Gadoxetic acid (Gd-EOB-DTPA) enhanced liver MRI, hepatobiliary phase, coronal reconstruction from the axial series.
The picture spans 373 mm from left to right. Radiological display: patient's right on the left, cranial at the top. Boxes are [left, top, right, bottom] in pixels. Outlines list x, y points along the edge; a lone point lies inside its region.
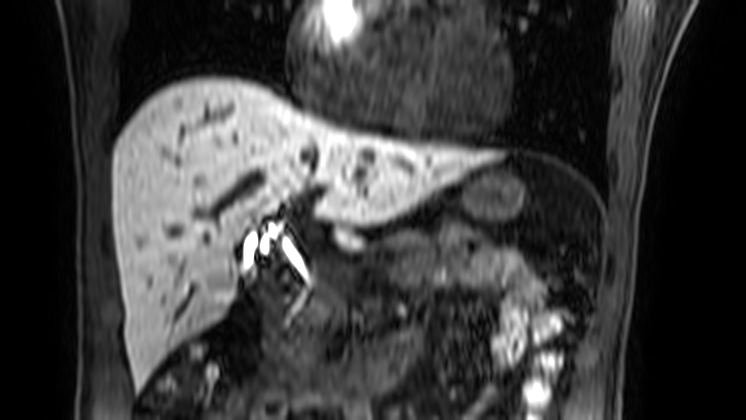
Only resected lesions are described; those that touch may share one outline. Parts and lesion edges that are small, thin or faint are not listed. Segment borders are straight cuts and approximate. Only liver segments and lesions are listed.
Couinaud segment I occupies outline 337,228 346,228 349,232 356,232 359,238 365,241 363,250 341,251 338,246 338,241 334,238 334,233. Couinaud segment II lies at outline 314,120 324,120 339,132 374,132 387,140 440,140 443,148 502,148 503,158 498,163 479,163 470,175 459,177 462,183 451,183 448,187 330,187 328,183 312,183 310,137. Couinaud segment III: outline 330,188 443,188 443,190 433,191 430,199 423,199 406,215 400,219 391,219 388,223 343,223 340,219 317,219 310,214 316,210 318,201. Couinaud segment IV occupies outline 262,84 284,96 295,105 295,112 302,112 313,122 309,137 311,186 259,219 254,215 256,193 252,185 260,154. Couinaud segment V lies at outline 116,212 253,212 231,245 237,277 235,298 227,301 231,310 209,323 208,331 173,347 138,395 132,394 136,377 124,346 128,325 120,294 124,277 114,254. Couinaud segment VIII is seen at outline 203,72 248,76 261,84 259,154 251,185 255,210 116,211 116,149 128,117 137,104 163,84.
No lesion that was later resected is cut by this slice.